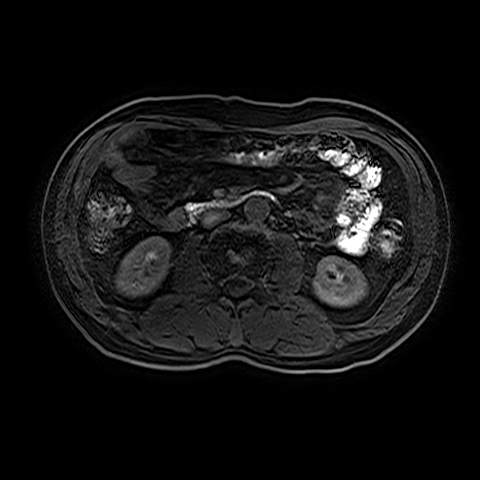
Preoperative liver MRI, hepatobiliary phase (gadoxetate), axial slice.
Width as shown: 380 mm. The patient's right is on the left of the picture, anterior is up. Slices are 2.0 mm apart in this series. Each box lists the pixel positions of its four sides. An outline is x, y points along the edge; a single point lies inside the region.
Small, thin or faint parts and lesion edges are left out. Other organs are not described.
The right paraspinal muscle group is seen at outline (209, 303) (227, 310) (231, 318) (231, 329) (227, 335) (210, 347) (179, 351) (151, 342) (141, 329) (140, 319) (142, 318). The left paraspinal muscle group lies at outline (249, 308) (287, 311) (320, 323) (330, 328) (331, 345) (327, 350) (319, 353) (294, 357) (279, 356) (272, 351) (254, 348) (250, 345) (243, 327) (244, 313).